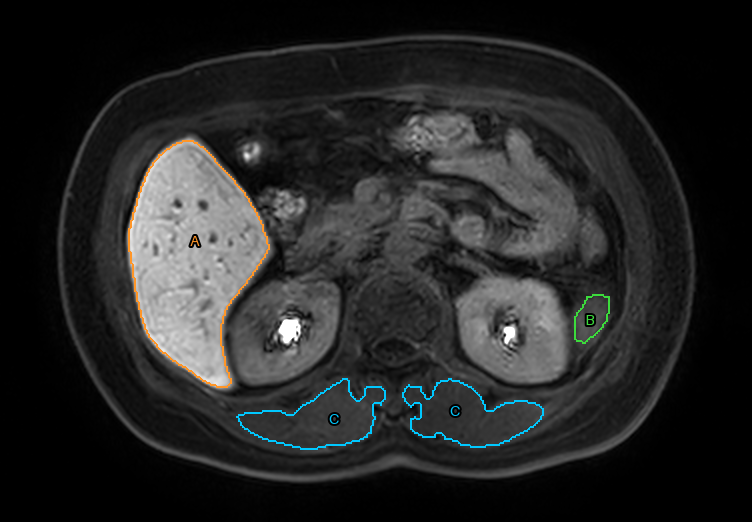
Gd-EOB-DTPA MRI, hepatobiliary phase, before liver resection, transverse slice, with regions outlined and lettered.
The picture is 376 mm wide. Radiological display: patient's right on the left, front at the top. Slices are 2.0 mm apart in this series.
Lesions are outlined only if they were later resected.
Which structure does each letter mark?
A: liver
B: spleen
C: back muscle group (paraspinal)